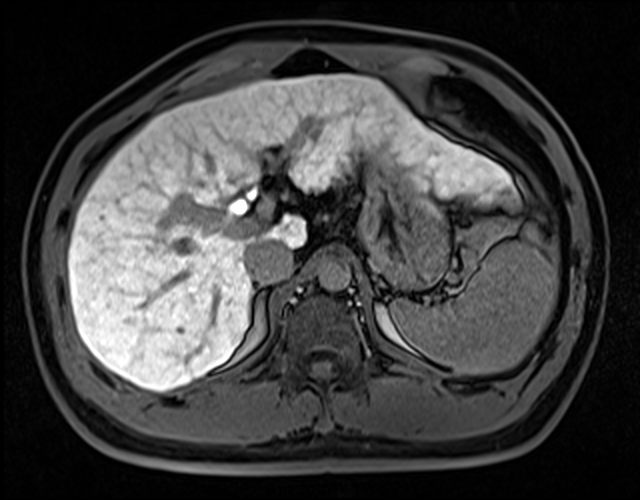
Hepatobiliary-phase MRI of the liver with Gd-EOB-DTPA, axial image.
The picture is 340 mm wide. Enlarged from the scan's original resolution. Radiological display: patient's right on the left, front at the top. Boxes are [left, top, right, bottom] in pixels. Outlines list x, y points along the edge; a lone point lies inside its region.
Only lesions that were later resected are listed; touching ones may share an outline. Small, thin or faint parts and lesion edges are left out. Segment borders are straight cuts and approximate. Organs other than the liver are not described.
Findings:
- Segment I: outline 286,214 297,214 298,216 301,216 305,220 305,225 307,226 307,239 305,240 305,243 299,247 294,247 293,249 281,241 276,241 275,239 266,237 266,232 272,226 275,226
- Segment III: outline 316,74 381,82 426,130 499,166 507,183 487,197 469,191 440,195 418,187 403,165 379,149 356,147 325,187 300,187 290,175 290,148 278,143 266,82
- Segment IV: outline 256,82 265,82 277,143 261,150 259,177 253,183 228,191 160,116 182,104
- Segment VII: outline 72,246 241,252 239,259 249,280 247,325 223,361 173,387 144,387 108,367 84,341 72,303
- Segment VIII: outline 156,118 167,124 229,192 199,210 197,229 208,236 219,234 241,242 241,251 72,245 80,208 92,186 112,158
This slice passes through no resected lesion.